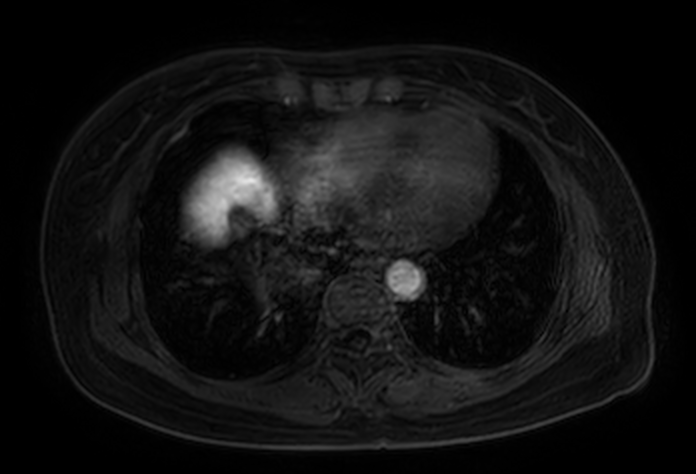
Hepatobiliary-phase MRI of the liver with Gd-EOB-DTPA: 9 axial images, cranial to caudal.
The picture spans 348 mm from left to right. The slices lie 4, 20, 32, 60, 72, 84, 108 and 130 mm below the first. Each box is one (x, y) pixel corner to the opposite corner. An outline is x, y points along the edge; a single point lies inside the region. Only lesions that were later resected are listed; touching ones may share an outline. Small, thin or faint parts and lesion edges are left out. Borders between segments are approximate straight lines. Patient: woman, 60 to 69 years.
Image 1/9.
Cuts segments IV and VIII. Liver lesion at (228, 204) to (255, 235), lying in segment VIII, partly also segment IV, measuring 16 mm on this slice, hypointense to the surrounding liver.
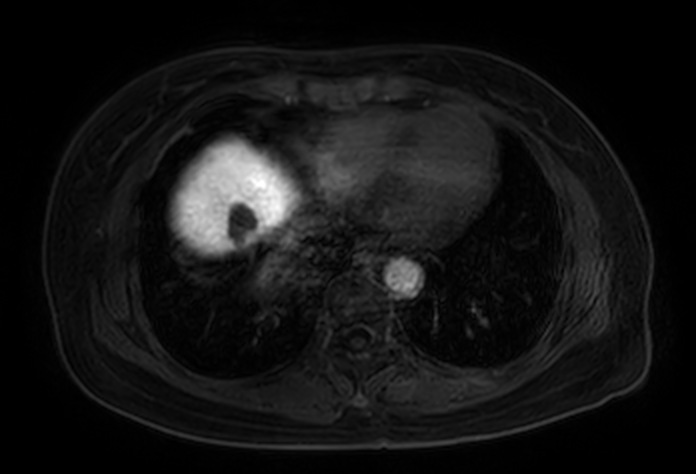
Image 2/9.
Cuts segments IV and VIII. Liver lesion at (228, 202) to (259, 245), located in segment VIII, partly also segment IV, longest diameter 22 mm here, darker than the surrounding parenchyma.
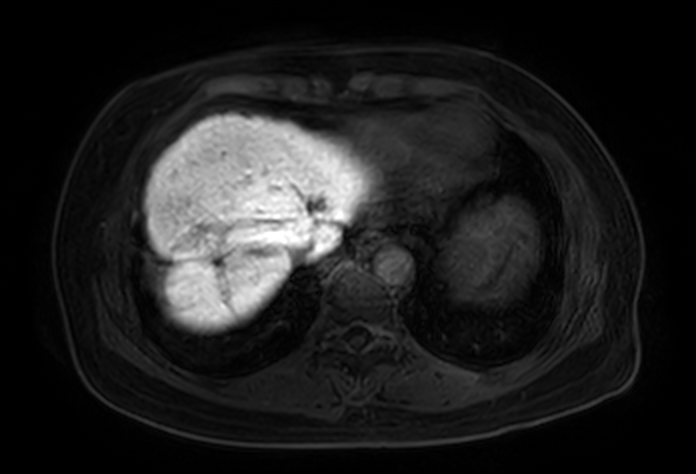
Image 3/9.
Cuts segments I, II, IV, VII and VIII.
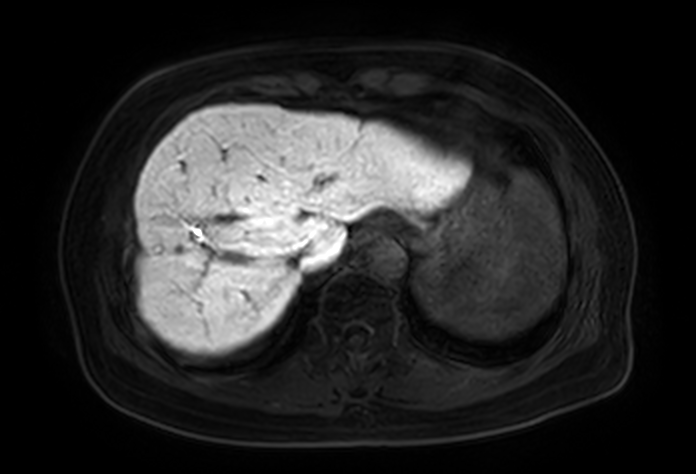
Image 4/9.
Cuts segments I, II, IV, VII and VIII.
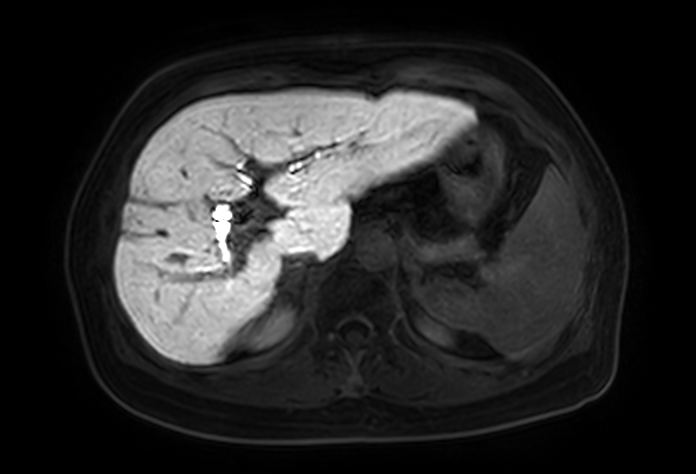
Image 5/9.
Cuts segments I, III, IV, V and VI.
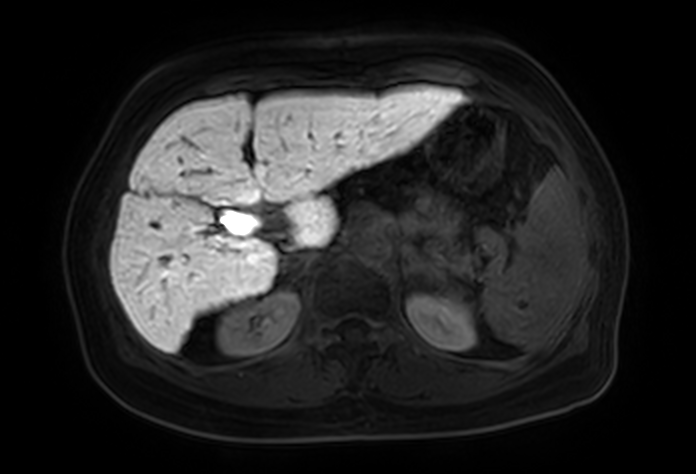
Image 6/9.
Cuts segments I, III, IV, V and VI.
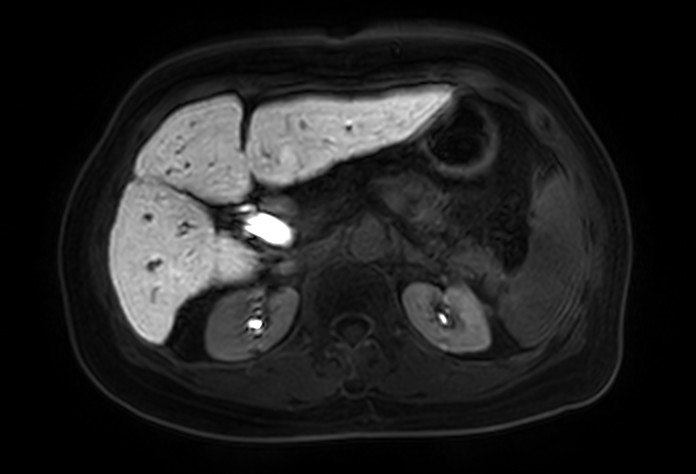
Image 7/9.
Cuts segments III, IV, V and VI.
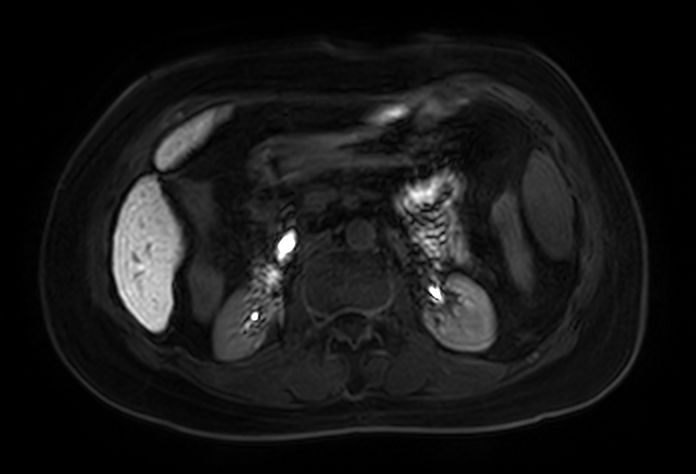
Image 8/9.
Cuts the liver.
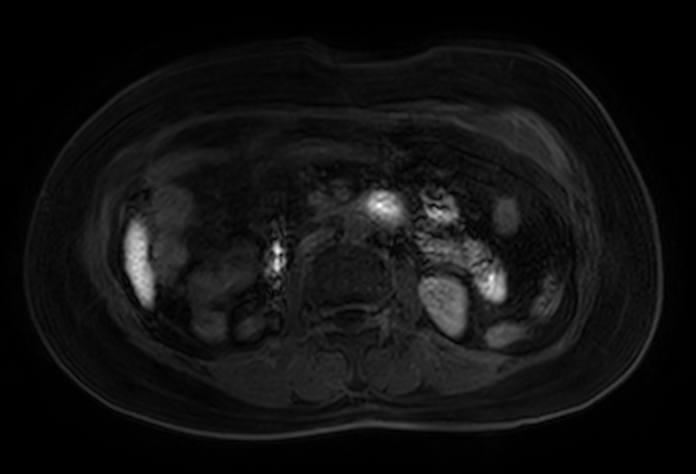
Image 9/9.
Cuts segment VI.
Impression: liver lesion in segment VIII, partly also segment IV, up to 22 mm across; later resected. Pathology result on record: hepatocellular carcinoma. Non-tumoral liver on pathology: fibrosis or cirrhosis.